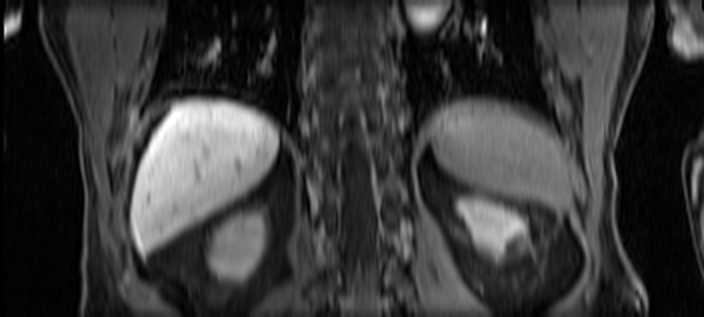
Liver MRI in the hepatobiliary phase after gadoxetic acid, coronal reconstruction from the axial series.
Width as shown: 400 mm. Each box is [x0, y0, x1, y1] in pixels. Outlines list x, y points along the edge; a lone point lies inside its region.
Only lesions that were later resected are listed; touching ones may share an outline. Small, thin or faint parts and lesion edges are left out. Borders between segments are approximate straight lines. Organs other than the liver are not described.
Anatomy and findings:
- Segment VI (right posterior section, inferior): outline 151,142 277,143 277,146 269,167 245,194 237,194 234,200 219,205 200,221 193,221 158,247 141,253 132,225 132,196 138,170
- Segment VII (right posterior section, superior): outline 183,100 226,100 229,106 246,106 271,122 277,142 153,142 162,122